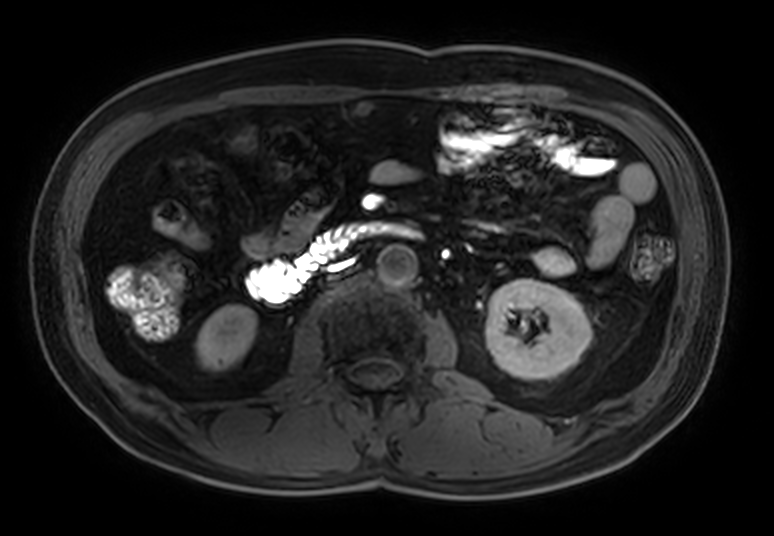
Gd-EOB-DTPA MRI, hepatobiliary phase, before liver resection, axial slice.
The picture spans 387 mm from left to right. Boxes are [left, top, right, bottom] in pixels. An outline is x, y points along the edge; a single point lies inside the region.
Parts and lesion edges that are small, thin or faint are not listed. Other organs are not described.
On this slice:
- Right back muscle group (paraspinal): outline 326,380 337,382 371,422 365,443 357,448 357,465 347,471 260,469 234,461 212,445 208,426 218,416 236,408 285,406
- Left back muscle group (paraspinal): outline 432,400 463,400 493,408 496,414 519,416 545,430 553,438 553,449 547,457 495,473 442,475 437,471 412,471 402,465 398,446 386,433 386,422 396,406 413,402 421,408